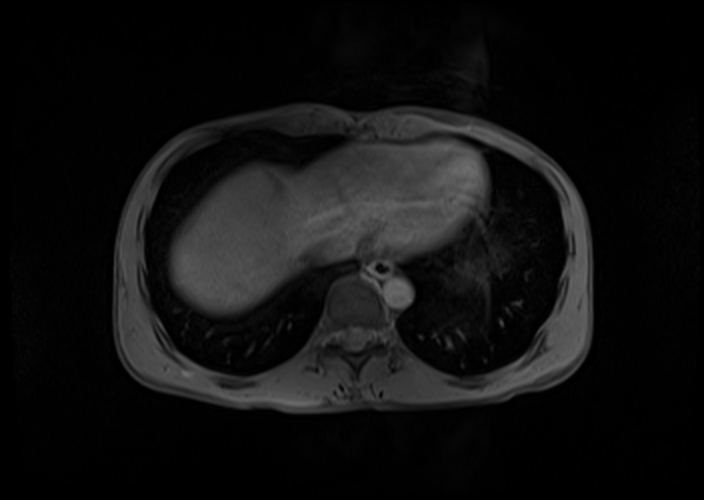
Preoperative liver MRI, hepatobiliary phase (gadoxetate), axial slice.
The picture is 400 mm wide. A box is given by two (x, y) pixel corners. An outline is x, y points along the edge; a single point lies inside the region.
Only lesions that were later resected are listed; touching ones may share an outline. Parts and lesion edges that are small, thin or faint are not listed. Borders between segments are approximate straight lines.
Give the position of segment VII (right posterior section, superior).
(231, 247).
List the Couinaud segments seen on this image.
Segments IV, VII and VIII.
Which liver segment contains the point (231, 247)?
Segment VII (right posterior section, superior).
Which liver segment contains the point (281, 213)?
Segment VIII (right anterior section, superior).